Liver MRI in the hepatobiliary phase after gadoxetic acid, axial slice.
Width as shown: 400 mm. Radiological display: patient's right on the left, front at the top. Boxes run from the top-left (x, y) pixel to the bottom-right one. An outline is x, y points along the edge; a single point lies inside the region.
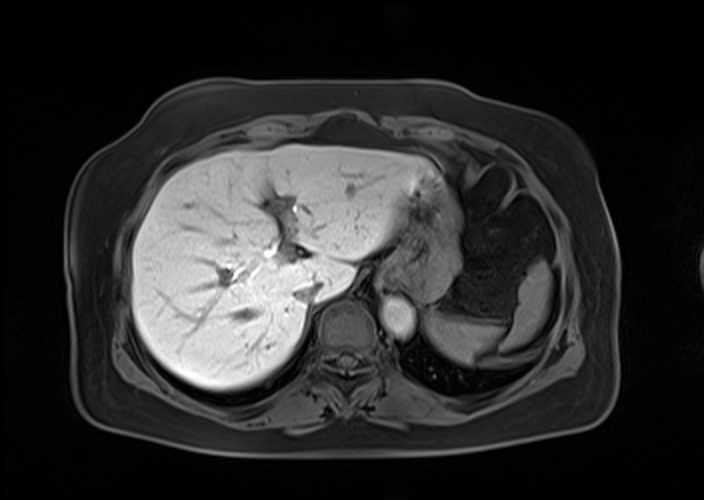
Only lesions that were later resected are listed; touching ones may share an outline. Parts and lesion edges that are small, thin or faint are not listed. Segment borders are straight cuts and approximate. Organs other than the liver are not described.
Segment I: outline 312,254 321,254 344,262 351,262 355,268 355,275 351,283 343,291 327,299 318,299 318,286 308,285 304,287 298,281 296,272 292,267 292,264 295,264 298,260 307,258. Segment III is seen at (268, 144) to (435, 261). Segment IV occupies outline 236,150 267,152 273,164 279,193 270,191 261,202 261,209 277,226 273,253 160,191 182,168. Segment VII is seen at outline 292,298 305,304 301,333 289,355 251,383 223,389 198,385 166,367 148,347 148,344. Segment VIII occupies outline 158,192 269,252 274,260 291,264 303,287 291,299 146,343 132,305 132,250.
This slice passes through no resected lesion.